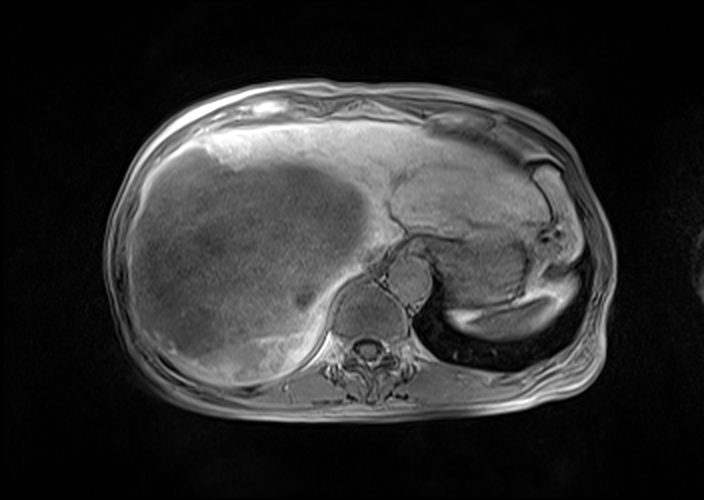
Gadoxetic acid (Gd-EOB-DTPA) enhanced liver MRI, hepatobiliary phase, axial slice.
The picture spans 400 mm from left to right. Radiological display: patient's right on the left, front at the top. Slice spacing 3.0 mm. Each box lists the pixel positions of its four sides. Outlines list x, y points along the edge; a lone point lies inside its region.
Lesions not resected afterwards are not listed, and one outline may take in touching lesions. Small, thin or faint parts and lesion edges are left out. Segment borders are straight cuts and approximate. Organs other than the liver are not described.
Segment I (caudate lobe): outline (384, 216) (391, 216) (401, 222) (403, 235) (389, 245) (368, 245) (366, 242) (370, 232). Segment II (left lateral section, superior) occupies outline (390, 124) (415, 126) (432, 136) (459, 140) (491, 154) (508, 170) (527, 178) (541, 192) (547, 202) (547, 219) (524, 225) (511, 233) (479, 239) (408, 229) (388, 215). Segment IV (left medial section) lies at outline (280, 122) (389, 124) (387, 215) (375, 224) (367, 241) (246, 129). Segment VII (right posterior section, superior) lies at outline (360, 252) (365, 267) (333, 292) (319, 337) (305, 359) (289, 373) (263, 383) (228, 385) (188, 375) (152, 345) (132, 303) (132, 300). Segment VIII (right anterior section, superior) is seen at outline (232, 126) (241, 126) (257, 138) (365, 240) (365, 249) (359, 253) (132, 299) (128, 232) (148, 176) (178, 146). The lesion occupies outline (194, 140) (234, 166) (278, 158) (311, 162) (347, 178) (369, 204) (361, 251) (327, 286) (323, 303) (295, 336) (293, 359) (279, 373) (238, 379) (225, 371) (200, 371) (156, 343) (140, 309) (134, 240) (146, 192) (174, 150), in segments VII and VIII, longest diameter 144 mm here, darker than the surrounding parenchyma.